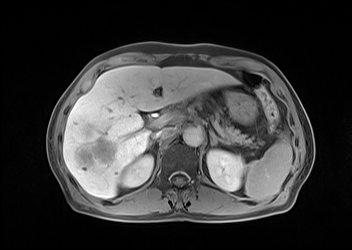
Gadoxetic acid (Gd-EOB-DTPA) enhanced liver MRI, hepatobiliary phase, axial image.
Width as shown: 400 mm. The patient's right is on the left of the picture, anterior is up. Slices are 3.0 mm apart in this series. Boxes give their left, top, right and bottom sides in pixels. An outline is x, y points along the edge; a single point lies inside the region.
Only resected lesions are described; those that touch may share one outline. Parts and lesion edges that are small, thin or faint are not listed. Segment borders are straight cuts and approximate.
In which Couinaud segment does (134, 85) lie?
S4.
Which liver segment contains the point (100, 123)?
S5.
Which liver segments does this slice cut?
S3, S4, S5 and S6.
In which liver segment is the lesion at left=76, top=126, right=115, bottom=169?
S5 with extension into S6.
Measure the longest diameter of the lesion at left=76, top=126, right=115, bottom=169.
About 52 mm.
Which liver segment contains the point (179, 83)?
S3.
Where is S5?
Outline (96, 82) (136, 111) (143, 121) (143, 128) (150, 132) (146, 136) (145, 143) (66, 163) (63, 153) (63, 145) (69, 115) (76, 102) (86, 94).
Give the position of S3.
Outline (166, 67) (216, 69) (230, 75) (240, 83) (218, 85) (202, 90) (178, 101) (163, 105) (162, 69).